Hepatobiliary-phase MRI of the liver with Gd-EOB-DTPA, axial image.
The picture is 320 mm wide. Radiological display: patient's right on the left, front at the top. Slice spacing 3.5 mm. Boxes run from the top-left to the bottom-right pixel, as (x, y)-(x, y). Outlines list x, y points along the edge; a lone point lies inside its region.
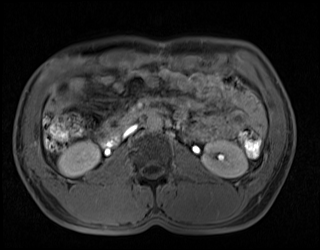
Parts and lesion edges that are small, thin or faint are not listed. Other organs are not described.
The right paraspinal musculature is seen at outline (135, 185) (147, 189) (151, 197) (150, 206) (143, 216) (137, 220) (127, 220) (117, 224) (86, 220) (77, 216) (67, 203) (67, 194) (72, 187) (98, 187) (104, 189) (114, 186) (126, 186) (130, 190). The left paraspinal musculature is seen at outline (180, 181) (226, 186) (237, 194) (236, 205) (228, 214) (216, 219) (198, 221) (172, 216) (163, 205) (158, 202) (158, 196) (162, 189) (171, 184) (177, 185).